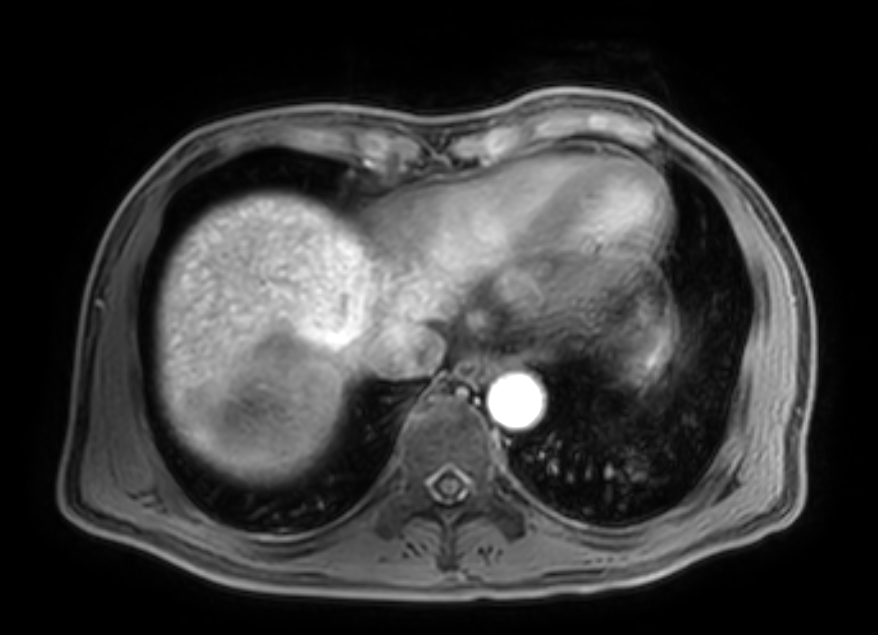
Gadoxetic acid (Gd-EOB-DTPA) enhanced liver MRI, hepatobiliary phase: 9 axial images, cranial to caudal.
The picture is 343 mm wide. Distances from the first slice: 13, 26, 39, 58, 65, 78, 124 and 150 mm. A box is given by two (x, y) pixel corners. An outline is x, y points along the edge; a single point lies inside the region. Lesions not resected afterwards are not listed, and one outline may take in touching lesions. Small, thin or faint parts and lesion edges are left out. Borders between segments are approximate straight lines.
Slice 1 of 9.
Seen here: segments IV, VII and VIII. Focal liver lesion 1 at (179, 320)-(347, 483), in segment VII, longest diameter 67 mm here, darker than the surrounding parenchyma.
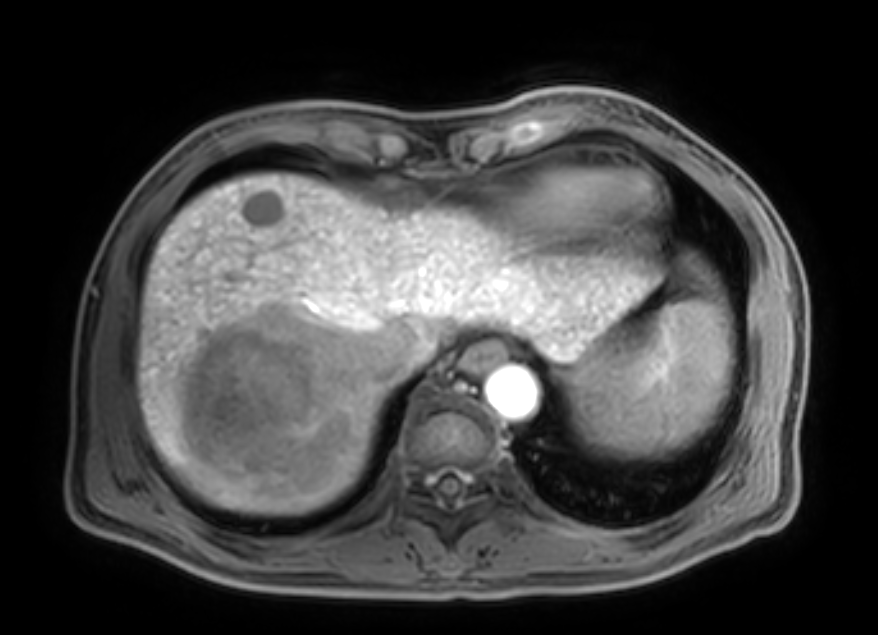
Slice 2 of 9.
Seen here: segments II, IV, VII and VIII. Focal liver lesion 1 at (176, 298)-(412, 508), lying in segment VII, partly also segment VIII, measuring 101 mm on this slice, darker than the surrounding parenchyma. Focal liver lesion 2 at (244, 191)-(286, 225), located in segment IV with extension into segment VIII, longest diameter 18 mm here, hypointense relative to the liver.
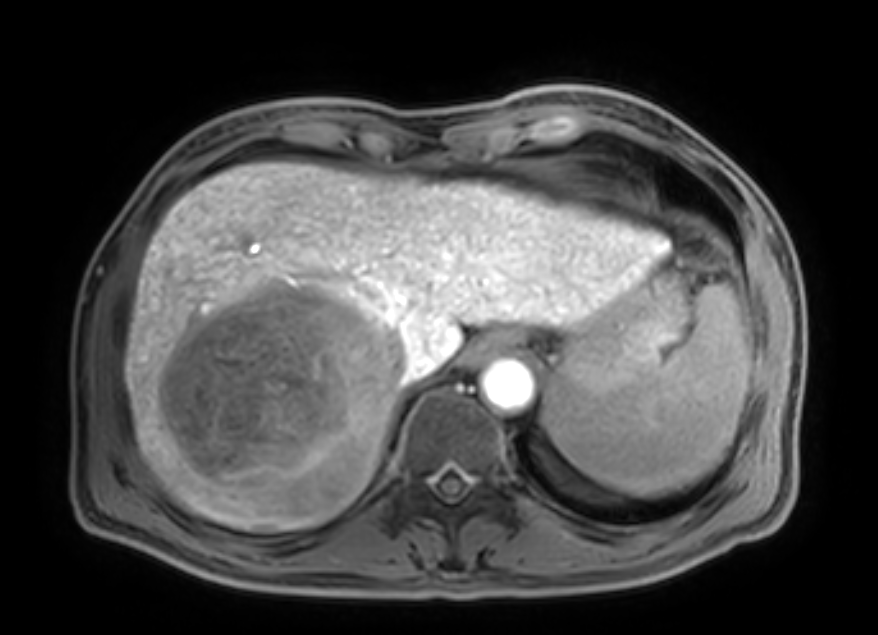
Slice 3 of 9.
Seen here: segments I, II, IV, VII and VIII. Focal liver lesion 1 at (158, 282)-(406, 526), located in segment VII, extending into segment VIII, longest diameter 101 mm here.
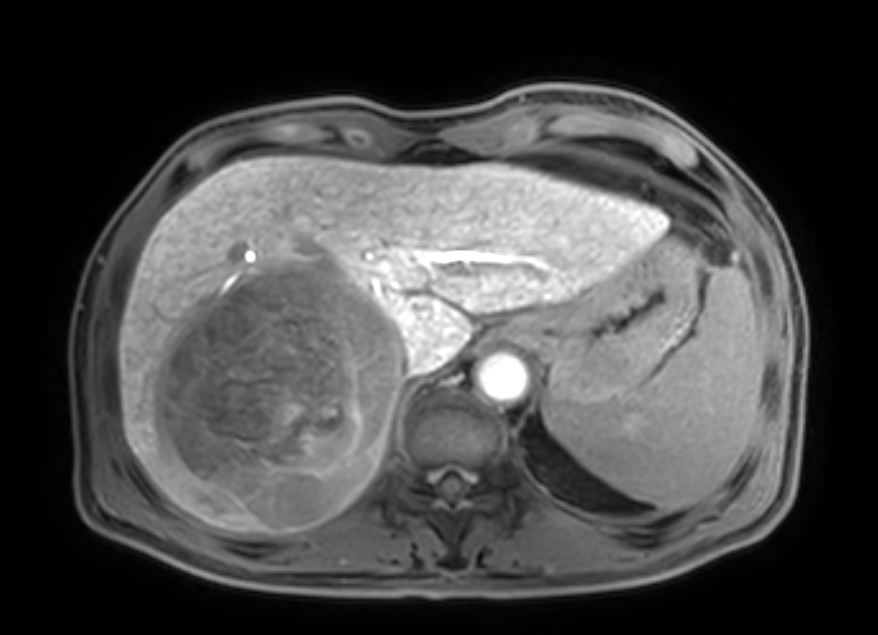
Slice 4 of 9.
Seen here: segments I, II, IV, VII and VIII. Focal liver lesion 1 at (159, 256)-(407, 530), lying in segment VII, extending into segment VIII, 110 mm across on this slice.
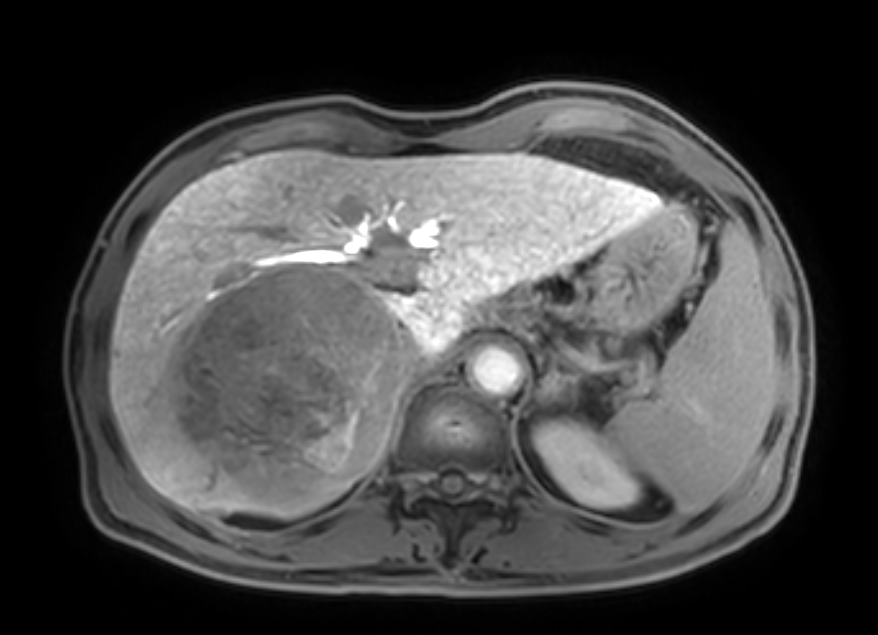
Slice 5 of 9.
Seen here: segments I, III, IV, V and VI. Focal liver lesion 1 at (174, 266)-(414, 514), in segment VI, extending into segment V, measuring 98 mm on this slice. Focal liver lesion 3 at (338, 197)-(363, 224), in segment IV, longest diameter 11 mm here, hypointense relative to the liver.
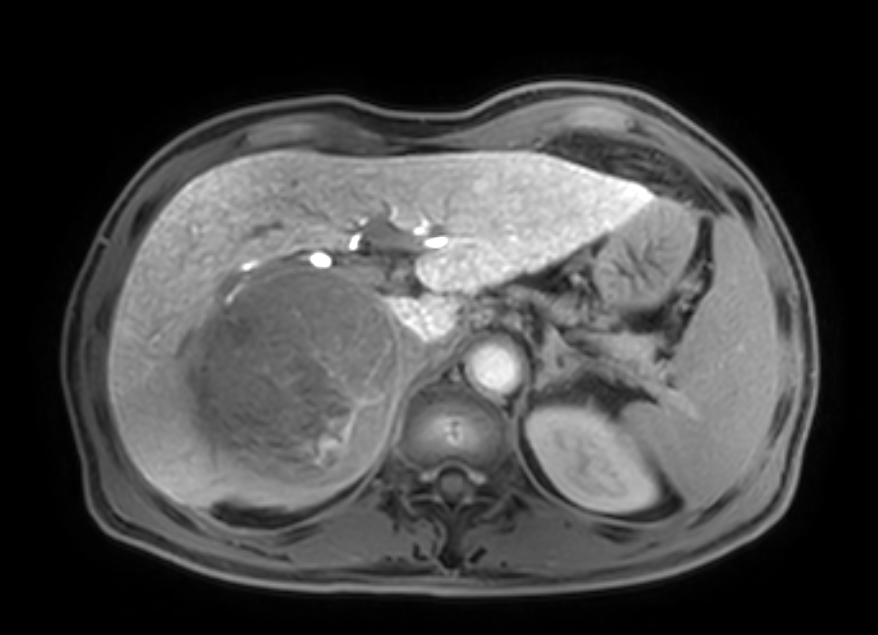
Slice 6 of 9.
Seen here: segments I, III, IV, V and VI. Focal liver lesion 1 at (181, 269)-(424, 490), lying in segment VI, extending into segment V, measuring 96 mm on this slice.
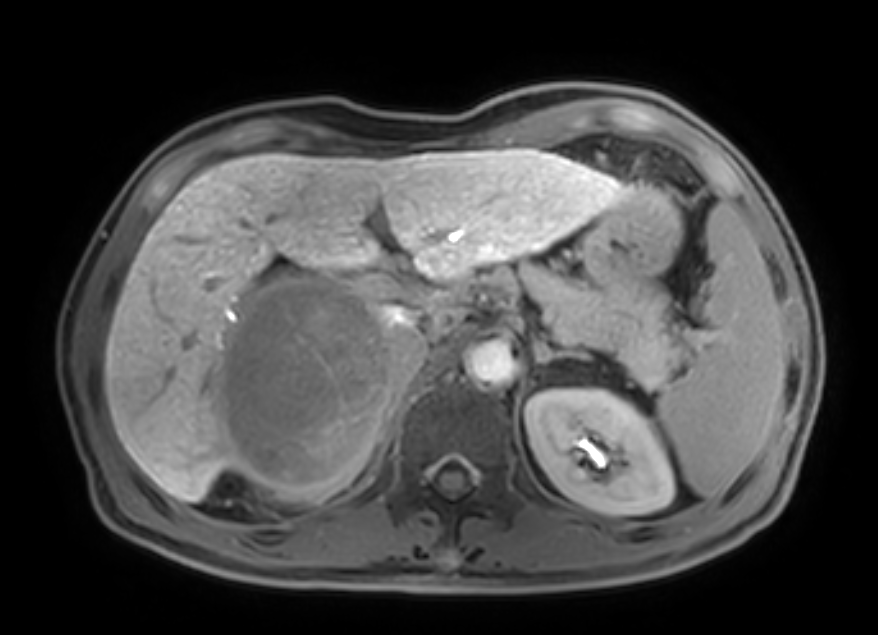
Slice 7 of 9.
Seen here: segments III, IV, V and VI. Focal liver lesion 1 at (218, 283)-(394, 491), located in segment VI, partly also segment V, measuring 82 mm on this slice.
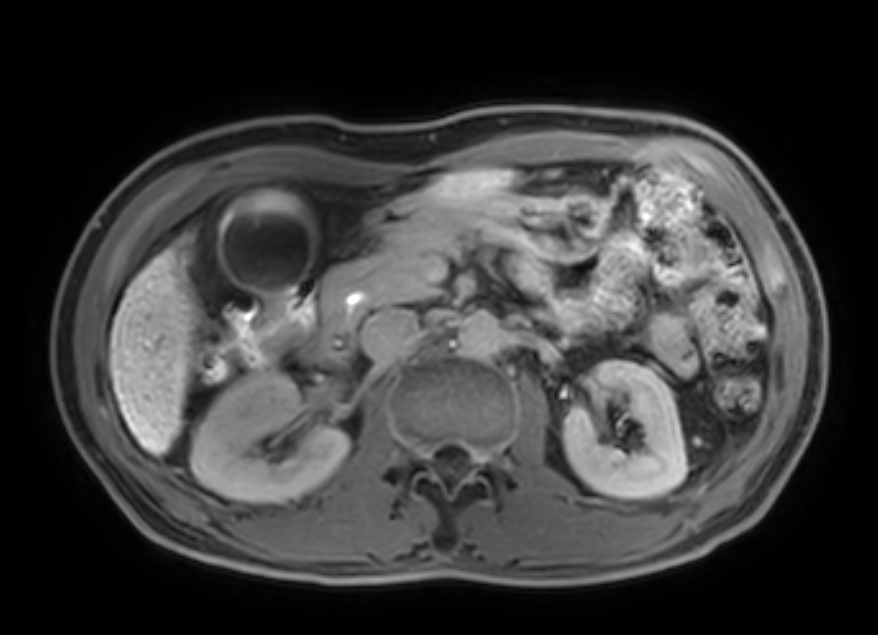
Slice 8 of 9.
Seen here: the liver.
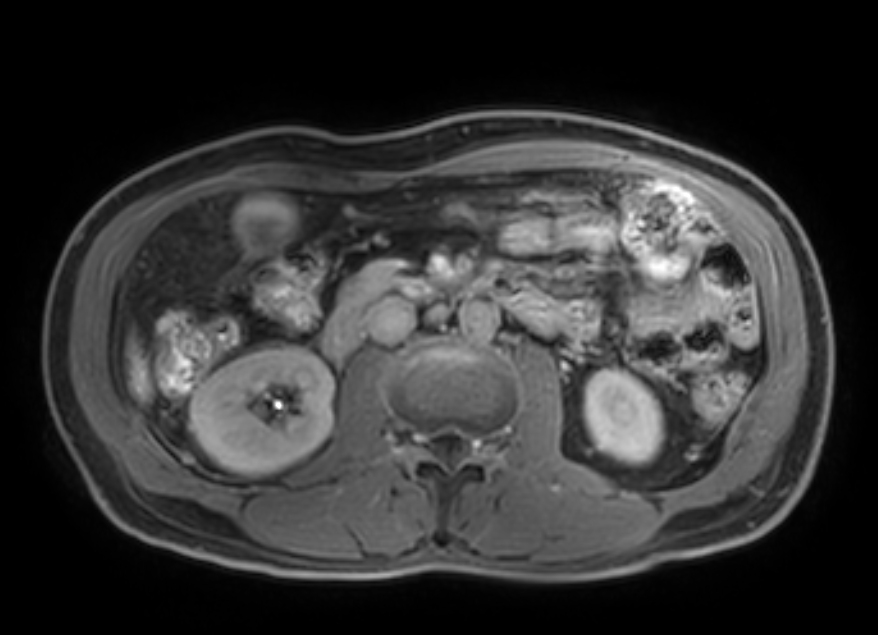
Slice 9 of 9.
Seen here: segment VI.
Summary: focal liver lesion 1 in segments V, VI, VII and VIII, up to 110 mm across; focal liver lesion 2 in segment IV, extending into segment VIII, up to 18 mm across; focal liver lesion 3 in segment IV, up to 11 mm across; later resected.